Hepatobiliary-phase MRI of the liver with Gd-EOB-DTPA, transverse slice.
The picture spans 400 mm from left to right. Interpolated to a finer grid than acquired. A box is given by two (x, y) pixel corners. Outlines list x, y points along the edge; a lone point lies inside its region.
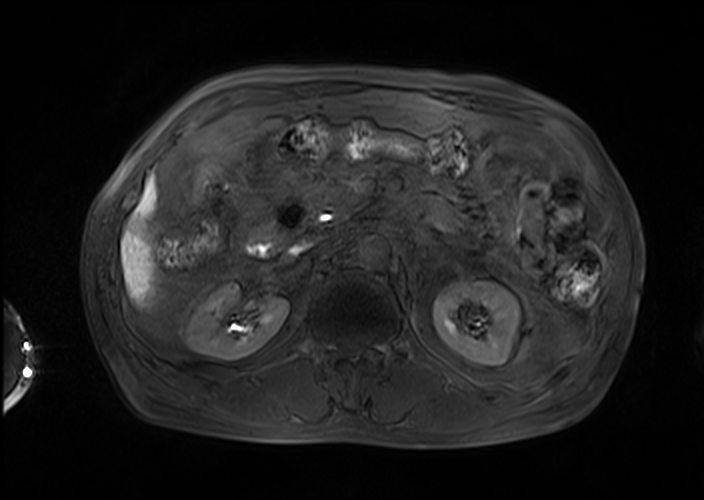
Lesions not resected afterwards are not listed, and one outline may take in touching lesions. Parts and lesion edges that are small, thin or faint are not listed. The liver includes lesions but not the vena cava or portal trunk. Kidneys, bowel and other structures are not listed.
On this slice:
- Liver: outline (150, 176) (155, 184) (155, 201) (151, 211) (144, 215) (143, 219) (137, 224) (137, 237) (147, 246) (147, 253) (151, 260) (151, 271) (149, 272) (151, 283) (147, 286) (143, 297) (134, 297) (126, 281) (122, 242) (124, 241) (124, 232) (128, 227) (128, 222) (138, 209) (138, 204) (142, 199) (142, 194) (148, 185)
- Right paraspinal muscle group: (291, 390)
- Left paraspinal muscle group: (418, 396)